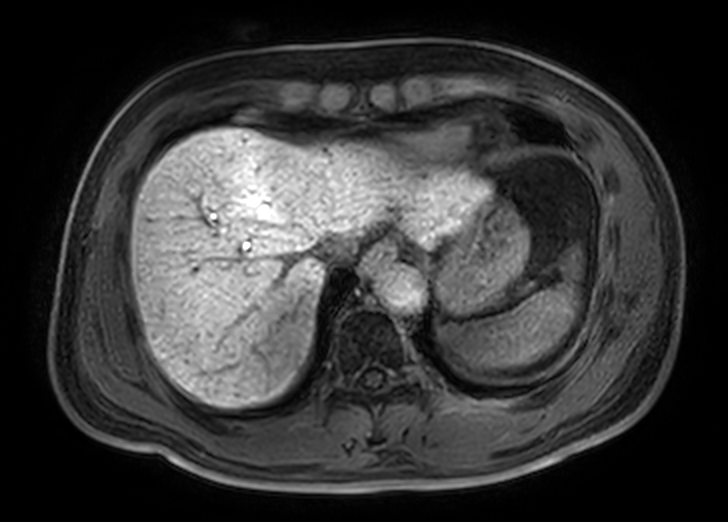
Gadoxetic acid (Gd-EOB-DTPA) enhanced liver MRI, hepatobiliary phase, axial slice.
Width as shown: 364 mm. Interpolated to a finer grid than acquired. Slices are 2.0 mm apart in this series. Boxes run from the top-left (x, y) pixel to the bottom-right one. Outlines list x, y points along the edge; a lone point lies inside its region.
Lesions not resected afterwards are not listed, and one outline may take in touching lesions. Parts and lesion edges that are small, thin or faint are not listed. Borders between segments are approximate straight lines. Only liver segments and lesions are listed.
Segment II is seen at (351, 186). Segment IV lies at (265, 171). Segment VII is seen at (237, 333). Segment VIII: (183, 218).
No lesion that was later resected is cut by this slice.